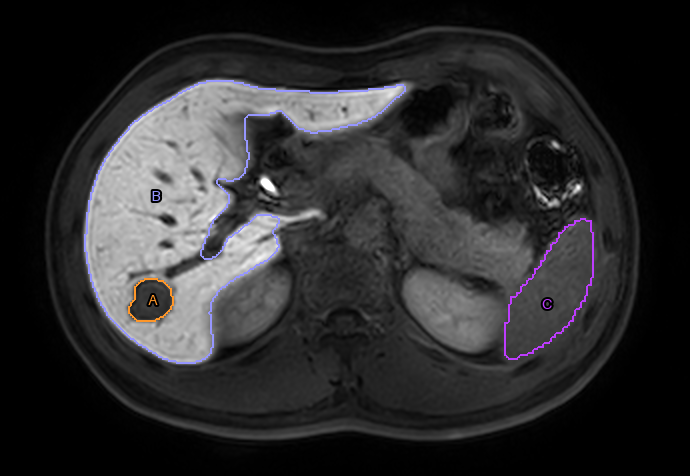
Gadoxetic acid (Gd-EOB-DTPA) enhanced liver MRI, hepatobiliary phase, axial slice, with lettered outlines.
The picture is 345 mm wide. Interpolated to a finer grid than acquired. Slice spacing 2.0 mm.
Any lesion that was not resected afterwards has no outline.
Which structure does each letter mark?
A: hepatic lesion (later resected)
B: liver
C: spleen